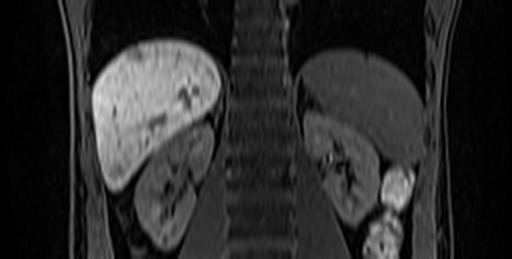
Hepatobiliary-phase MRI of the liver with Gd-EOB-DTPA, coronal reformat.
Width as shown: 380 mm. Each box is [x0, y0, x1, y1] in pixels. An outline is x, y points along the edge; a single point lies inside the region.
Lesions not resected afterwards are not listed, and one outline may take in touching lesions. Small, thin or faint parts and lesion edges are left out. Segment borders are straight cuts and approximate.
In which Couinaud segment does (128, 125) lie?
Segment VI.
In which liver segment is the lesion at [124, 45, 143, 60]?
Segment VII.
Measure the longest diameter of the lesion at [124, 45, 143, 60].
About 16 mm.
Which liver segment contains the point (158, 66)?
Segment VII.
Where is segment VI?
Outline 94,93 217,95 213,104 201,116 185,124 183,128 177,128 166,141 162,141 150,153 146,153 121,189 110,189 98,156 96,122 92,108.
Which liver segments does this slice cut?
Segments VI and VII.
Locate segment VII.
Outline 145,40 186,40 189,45 197,45 199,49 203,49 217,69 217,92 94,92 94,86 106,65 114,57 118,57 128,45 142,45.